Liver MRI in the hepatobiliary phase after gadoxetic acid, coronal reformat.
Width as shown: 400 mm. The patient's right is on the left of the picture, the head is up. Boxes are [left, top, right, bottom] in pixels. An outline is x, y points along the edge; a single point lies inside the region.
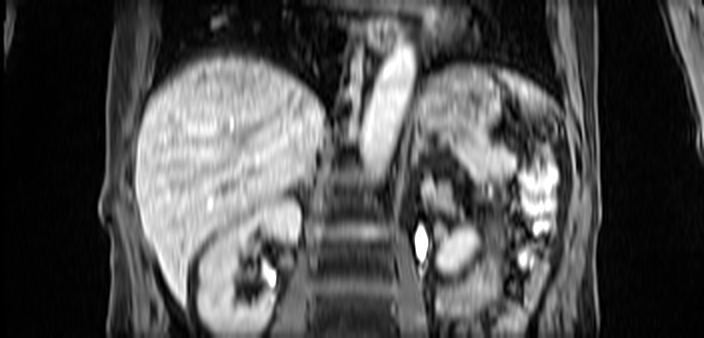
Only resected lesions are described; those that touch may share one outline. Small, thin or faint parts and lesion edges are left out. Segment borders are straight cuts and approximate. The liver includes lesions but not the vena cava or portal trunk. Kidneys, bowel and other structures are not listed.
{"liver": "[136, 58, 321, 305]"}